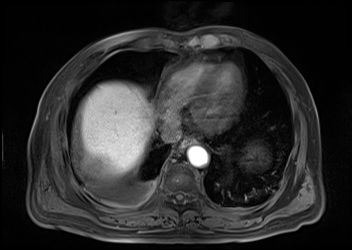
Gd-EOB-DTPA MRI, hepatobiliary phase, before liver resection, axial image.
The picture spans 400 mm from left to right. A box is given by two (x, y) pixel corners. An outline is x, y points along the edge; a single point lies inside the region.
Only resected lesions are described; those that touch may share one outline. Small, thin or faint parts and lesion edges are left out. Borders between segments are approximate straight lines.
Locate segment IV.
Outline (111, 83) (119, 83) (135, 88) (146, 105) (146, 117) (96, 90) (100, 86).
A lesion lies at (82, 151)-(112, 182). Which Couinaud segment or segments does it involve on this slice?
Segment VII.
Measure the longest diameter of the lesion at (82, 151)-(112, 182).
About 36 mm.
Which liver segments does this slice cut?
Segments IV, VII and VIII.
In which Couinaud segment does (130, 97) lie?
Segment IV.
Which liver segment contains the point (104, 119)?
Segment VIII.